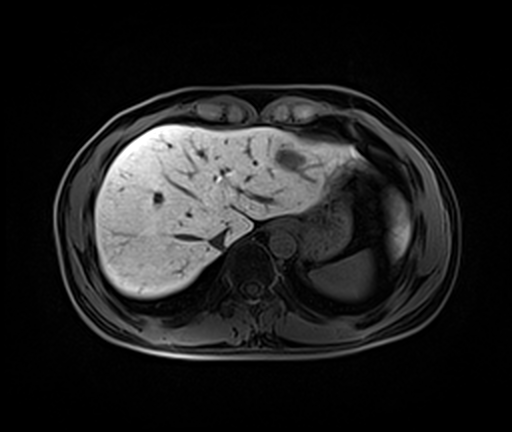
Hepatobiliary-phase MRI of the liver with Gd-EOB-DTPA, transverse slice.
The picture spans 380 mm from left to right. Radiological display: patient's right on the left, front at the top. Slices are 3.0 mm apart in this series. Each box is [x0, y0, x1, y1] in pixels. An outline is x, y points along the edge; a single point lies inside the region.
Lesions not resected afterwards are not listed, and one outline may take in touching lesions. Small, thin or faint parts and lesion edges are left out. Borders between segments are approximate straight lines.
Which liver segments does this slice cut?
S1, S2, S4, S7 and S8.
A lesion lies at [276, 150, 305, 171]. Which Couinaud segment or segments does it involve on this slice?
S2.
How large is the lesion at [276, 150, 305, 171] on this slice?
About 23 mm.
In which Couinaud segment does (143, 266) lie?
S7.